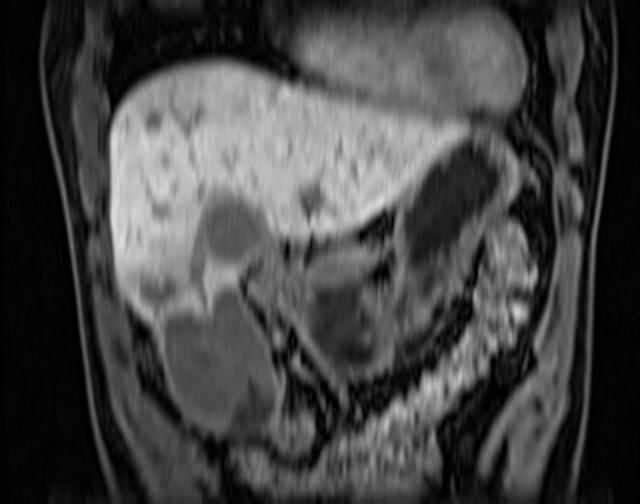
Hepatobiliary-phase MRI of the liver with Gd-EOB-DTPA, coronal reformatted image.
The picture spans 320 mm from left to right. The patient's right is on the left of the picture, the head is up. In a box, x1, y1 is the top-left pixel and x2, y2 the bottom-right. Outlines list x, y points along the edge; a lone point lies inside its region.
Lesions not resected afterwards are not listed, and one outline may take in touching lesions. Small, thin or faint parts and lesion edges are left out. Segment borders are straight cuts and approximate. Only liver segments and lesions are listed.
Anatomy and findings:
- Segment II: outline 338,105 376,105 379,112 412,112 415,119 456,119 465,131 456,146 437,155 420,181 324,181 336,145
- Segment III: outline 323,181 408,182 409,187 403,188 394,202 385,202 382,209 375,209 356,230 333,230 330,237 321,237 318,230 312,229 312,218 324,201
- Segment IV: outline 229,63 260,70 295,91 337,99 335,145 321,188 303,188 299,197 307,218 304,244 292,237 270,244 266,225 234,188
- Segment V: outline 233,188 265,225 267,257 285,260 251,265 235,281 271,344 269,362 285,372 275,414 279,425 263,426 258,440 211,440 188,425 160,362 156,330 120,292 116,278 112,189
- Segment VIII: outline 181,63 227,64 231,78 233,145 229,173 233,176 233,187 112,188 110,134 116,113 139,84 146,84 149,77 160,77 163,70 178,70
- Focal liver lesion 1: outline 213,182 263,204 271,236 261,250 285,260 248,272 205,260 217,278 203,285 247,295 269,362 285,372 279,425 258,440 211,440 188,425 160,362 162,323 118,285 190,271; in segment V; measuring 131 mm on this slice; hypointense relative to the liver
- Focal liver lesion 2: outline 149,105 162,105 163,106 163,117 161,120 161,124 157,127 156,132 145,132 144,131 144,120 146,117 146,113; in segment VIII; measuring 16 mm on this slice; hypointense to the surrounding liver